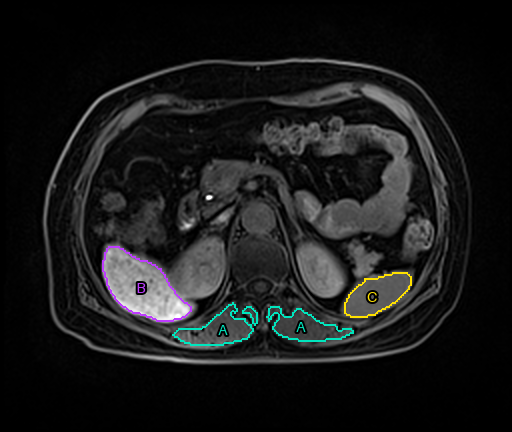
Gd-EOB-DTPA MRI, hepatobiliary phase, before liver resection, transverse slice, with lettered outlines.
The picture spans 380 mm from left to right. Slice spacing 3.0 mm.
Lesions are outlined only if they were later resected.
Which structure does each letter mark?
A: paraspinal muscle group (erector spinae)
B: liver
C: spleen